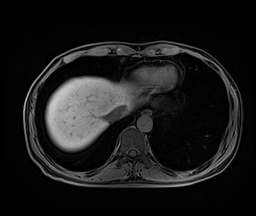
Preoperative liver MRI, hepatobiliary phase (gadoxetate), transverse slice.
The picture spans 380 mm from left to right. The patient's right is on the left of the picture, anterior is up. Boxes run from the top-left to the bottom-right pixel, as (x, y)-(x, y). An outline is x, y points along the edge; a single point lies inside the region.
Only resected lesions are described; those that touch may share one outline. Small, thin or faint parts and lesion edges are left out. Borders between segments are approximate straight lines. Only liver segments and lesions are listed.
{"segment 2": "(122, 94)", "segment 4": "(94, 90)", "segment 7": "(78, 140)", "segment 8": "(65, 114)"}
No resected lesion lies on this slice.